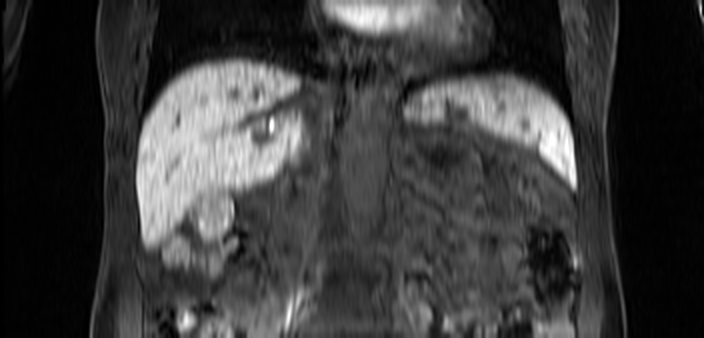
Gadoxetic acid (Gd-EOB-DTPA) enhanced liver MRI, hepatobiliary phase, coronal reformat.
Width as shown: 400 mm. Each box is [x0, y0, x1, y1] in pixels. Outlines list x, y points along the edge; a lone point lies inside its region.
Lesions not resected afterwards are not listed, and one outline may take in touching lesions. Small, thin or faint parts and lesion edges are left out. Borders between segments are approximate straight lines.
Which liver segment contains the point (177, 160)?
Couinaud segment V.
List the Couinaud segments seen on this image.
Couinaud segments I, II, III, V, VI, VII and VIII.